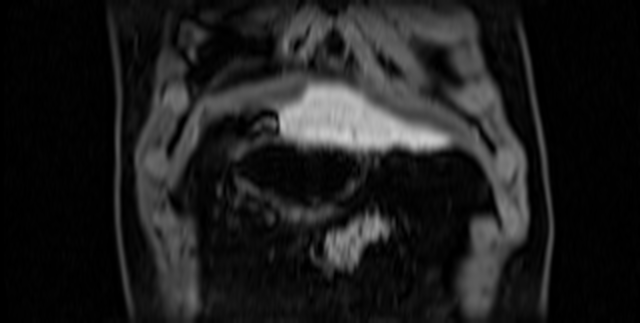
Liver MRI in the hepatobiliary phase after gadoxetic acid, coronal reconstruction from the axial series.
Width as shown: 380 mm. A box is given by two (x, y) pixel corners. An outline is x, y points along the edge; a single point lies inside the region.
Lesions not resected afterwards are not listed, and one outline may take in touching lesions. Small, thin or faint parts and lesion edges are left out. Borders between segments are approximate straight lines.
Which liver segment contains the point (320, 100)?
Couinaud segment II.
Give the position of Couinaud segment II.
Outline (311, 86) (344, 86) (347, 91) (362, 96) (377, 111) (384, 111) (385, 115) (282, 115) (289, 106) (300, 101).
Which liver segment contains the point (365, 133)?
Couinaud segment III.
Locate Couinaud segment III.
Outline (281, 116) (394, 116) (405, 126) (420, 126) (423, 131) (434, 131) (443, 137) (443, 145) (437, 145) (435, 150) (412, 150) (410, 145) (354, 150) (352, 145) (316, 145) (314, 140) (285, 140) (280, 129).
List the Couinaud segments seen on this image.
Couinaud segments II and III.